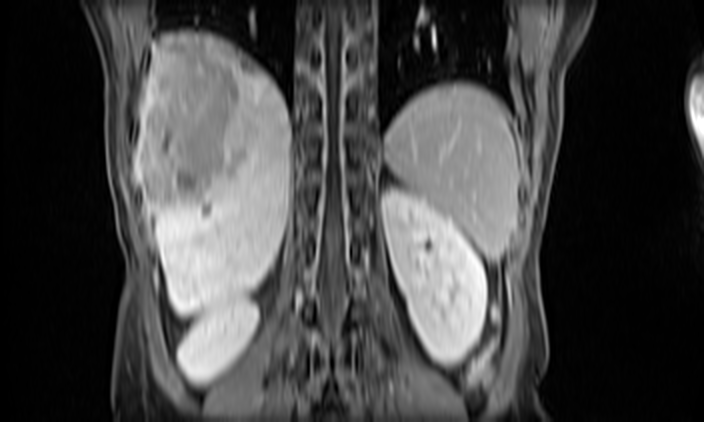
Liver MRI in the hepatobiliary phase after gadoxetic acid, coronal reformatted image.
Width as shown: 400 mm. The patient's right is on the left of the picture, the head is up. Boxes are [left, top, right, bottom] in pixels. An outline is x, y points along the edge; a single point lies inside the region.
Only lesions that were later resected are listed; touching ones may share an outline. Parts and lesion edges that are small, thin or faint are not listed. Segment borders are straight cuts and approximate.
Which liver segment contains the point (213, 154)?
Segment VII.
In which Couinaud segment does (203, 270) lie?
Segment VI.
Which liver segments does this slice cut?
Segments VI and VII.
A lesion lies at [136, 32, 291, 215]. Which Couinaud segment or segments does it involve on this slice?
Segment VII.
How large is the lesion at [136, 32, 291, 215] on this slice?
About 117 mm.